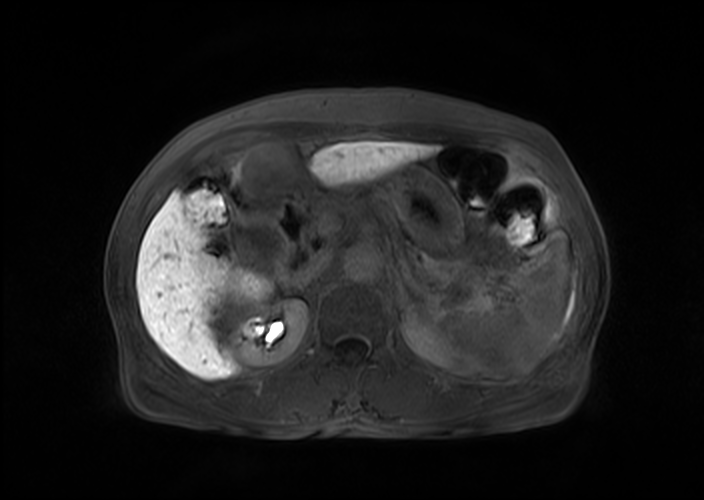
Preoperative liver MRI, hepatobiliary phase (gadoxetate), transverse slice.
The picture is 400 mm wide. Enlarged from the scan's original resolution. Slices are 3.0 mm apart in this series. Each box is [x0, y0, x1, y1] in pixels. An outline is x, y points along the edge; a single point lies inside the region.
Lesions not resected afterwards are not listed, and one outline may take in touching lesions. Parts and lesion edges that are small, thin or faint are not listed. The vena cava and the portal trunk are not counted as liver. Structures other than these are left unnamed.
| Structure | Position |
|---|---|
| liver | outline 172,194 179,198 183,215 199,234 199,251 213,256 221,272 221,287 209,306 207,327 215,349 231,364 229,377 202,377 186,369 152,337 140,311 136,283 140,248 152,220 and point (266, 172) and point (252, 285) and outline 342,142 411,142 441,147 435,153 404,161 373,177 328,183 310,167 312,156 |
| spleen | outline 550,250 561,256 565,274 561,317 553,337 527,361 498,365 448,339 444,324 456,312 487,316 513,310 530,289 |
| right back muscle group (paraspinal) | (307, 397) |
| left back muscle group (paraspinal) | (407, 394) |
| hepatic lesion | outline 256,142 281,142 297,160 297,181 293,189 271,203 250,203 242,199 228,181 230,164; measuring 41 mm on this slice |